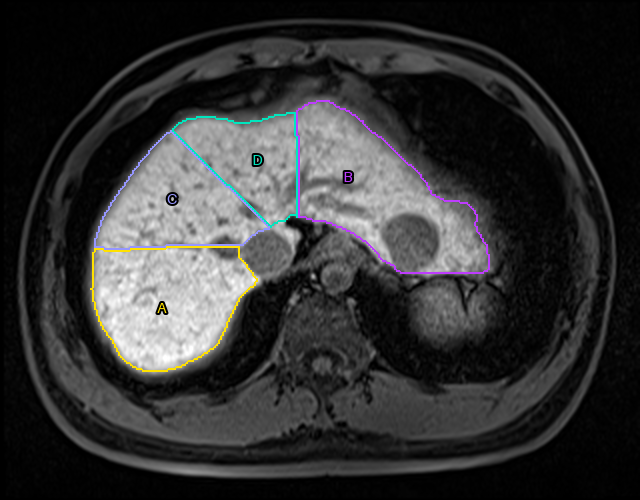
Preoperative liver MRI, hepatobiliary phase (gadoxetate), axial slice, with regions outlined and lettered.
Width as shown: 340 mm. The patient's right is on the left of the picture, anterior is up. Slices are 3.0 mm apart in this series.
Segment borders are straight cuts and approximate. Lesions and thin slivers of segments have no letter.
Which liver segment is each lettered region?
A: segment VII
B: segment II
C: segment VIII
D: segment IV